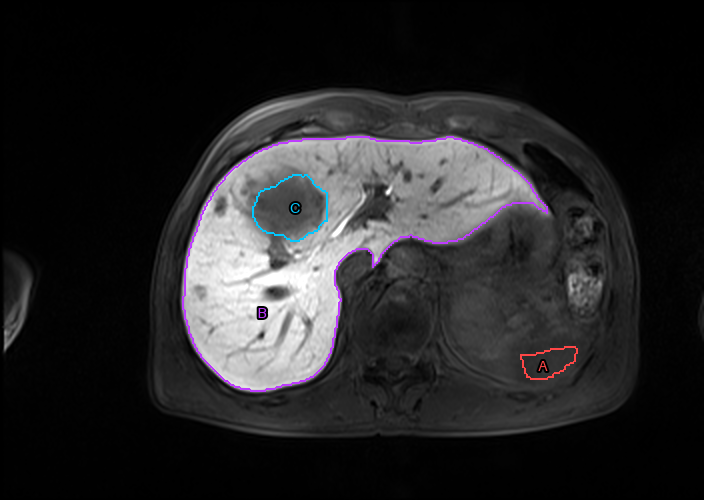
Gd-EOB-DTPA MRI, hepatobiliary phase, before liver resection, transverse slice, with regions outlined and lettered.
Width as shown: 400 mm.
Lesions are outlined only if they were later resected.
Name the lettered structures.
A: spleen
B: liver
C: focal liver lesion (later resected)